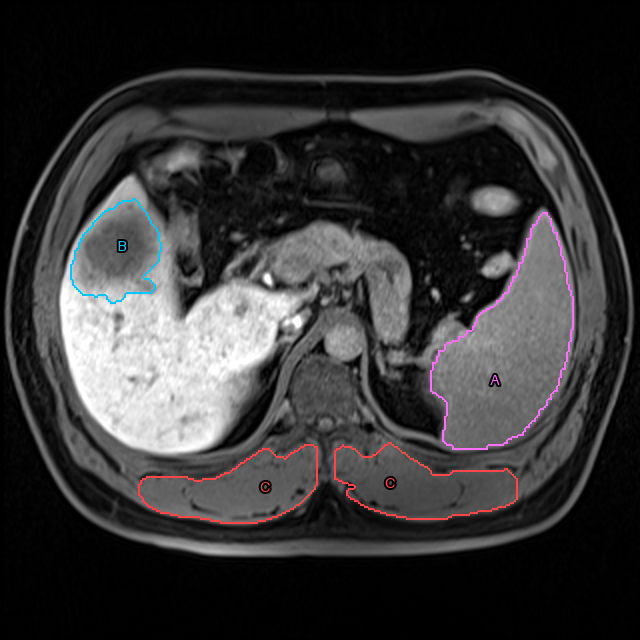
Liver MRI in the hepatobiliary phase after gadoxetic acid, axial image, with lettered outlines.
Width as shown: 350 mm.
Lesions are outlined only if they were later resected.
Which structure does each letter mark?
A: spleen
B: liver lesion (later resected)
C: back muscle group (paraspinal)